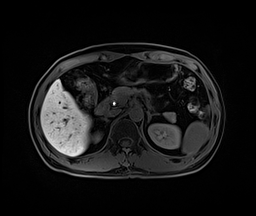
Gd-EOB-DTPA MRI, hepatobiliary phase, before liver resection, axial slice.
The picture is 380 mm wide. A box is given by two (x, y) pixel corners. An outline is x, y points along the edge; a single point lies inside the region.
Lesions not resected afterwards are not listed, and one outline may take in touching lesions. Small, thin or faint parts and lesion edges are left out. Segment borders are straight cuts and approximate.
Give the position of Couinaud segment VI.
(42, 117)-(89, 156).
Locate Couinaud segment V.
Outline (58, 79) (59, 79) (62, 89) (70, 94) (76, 105) (81, 109) (89, 118) (68, 116) (41, 117) (41, 110) (43, 107) (45, 97) (51, 85) (57, 81).
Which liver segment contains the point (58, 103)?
Couinaud segment V.
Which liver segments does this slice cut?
Couinaud segments V and VI.
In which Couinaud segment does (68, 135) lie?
Couinaud segment VI.